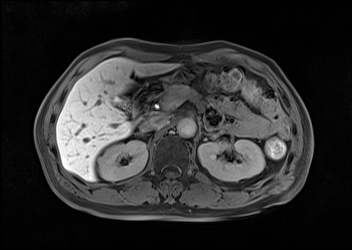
Gadoxetic acid (Gd-EOB-DTPA) enhanced liver MRI, hepatobiliary phase, axial slice.
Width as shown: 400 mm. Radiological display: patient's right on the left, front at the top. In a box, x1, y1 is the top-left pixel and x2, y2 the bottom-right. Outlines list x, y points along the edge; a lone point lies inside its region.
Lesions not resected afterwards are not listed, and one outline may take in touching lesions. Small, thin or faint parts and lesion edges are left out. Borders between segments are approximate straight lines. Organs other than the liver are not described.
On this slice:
- Segment 3: outline 141,63 180,63 180,66 160,74 140,77 139,73 142,71
- Segment 4: outline 116,57 124,57 136,62 140,62 141,71 138,74 135,74 134,71 129,72 129,78 132,80 132,82 130,82 122,92 116,93 115,96 80,78 100,63
- Segment 5: outline 79,79 114,96 111,99 111,105 122,112 126,116 126,121 131,122 132,125 58,145 56,140 57,120 69,94
- Segment 6: outline 129,126 133,126 129,136 114,141 97,154 93,165 95,181 87,181 81,176 67,170 63,166 58,146